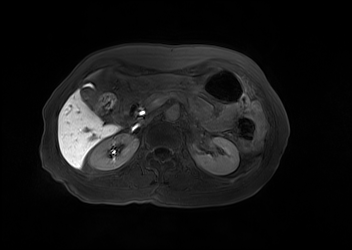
Gadoxetic acid (Gd-EOB-DTPA) enhanced liver MRI, hepatobiliary phase, transverse slice.
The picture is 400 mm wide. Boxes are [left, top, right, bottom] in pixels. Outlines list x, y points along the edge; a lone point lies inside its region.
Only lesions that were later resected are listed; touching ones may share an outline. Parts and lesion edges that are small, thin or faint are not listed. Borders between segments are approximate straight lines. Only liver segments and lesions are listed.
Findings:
- Segment V (right anterior section, inferior): outline 79,89 81,100 98,117 102,122 102,125 117,126 117,131 104,136 90,148 66,154 64,157 61,153 58,140 58,117 67,100
- Segment VI (right posterior section, inferior): outline 87,149 89,149 89,150 85,154 81,163 81,167 79,169 71,165 65,159 66,155
No resected lesion lies on this slice.